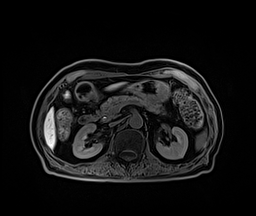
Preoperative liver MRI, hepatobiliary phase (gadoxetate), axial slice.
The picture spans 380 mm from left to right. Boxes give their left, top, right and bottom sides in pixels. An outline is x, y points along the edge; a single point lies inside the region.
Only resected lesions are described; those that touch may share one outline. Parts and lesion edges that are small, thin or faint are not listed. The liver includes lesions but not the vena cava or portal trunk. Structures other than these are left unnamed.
Liver: outline (51, 108) (52, 108) (53, 110) (53, 126) (54, 127) (54, 144) (52, 148) (51, 148) (48, 145) (44, 133) (45, 119) and outline (118, 83) (122, 83) (121, 84) (120, 84) (118, 86) (117, 86) (116, 87) (114, 87) (113, 88) (112, 88) (111, 89) (108, 89) (107, 88) (109, 86) (110, 86) (111, 85) (112, 85) (113, 84) (117, 84). The spleen lies at outline (206, 129) (206, 137) (205, 138) (205, 140) (204, 141) (203, 144) (201, 146) (201, 147) (198, 150) (197, 150) (196, 149) (196, 146) (195, 145) (195, 139) (196, 138) (197, 135) (200, 134). The right paraspinal musculature occupies outline (101, 161) (110, 162) (110, 166) (112, 168) (114, 167) (115, 162) (117, 162) (123, 169) (124, 174) (83, 174) (78, 169) (79, 167) (82, 166) (94, 166). The left paraspinal musculature is seen at outline (144, 159) (151, 160) (162, 168) (176, 167) (177, 169) (165, 174) (133, 175) (133, 172) (135, 171) (135, 165) (137, 163) (140, 163).